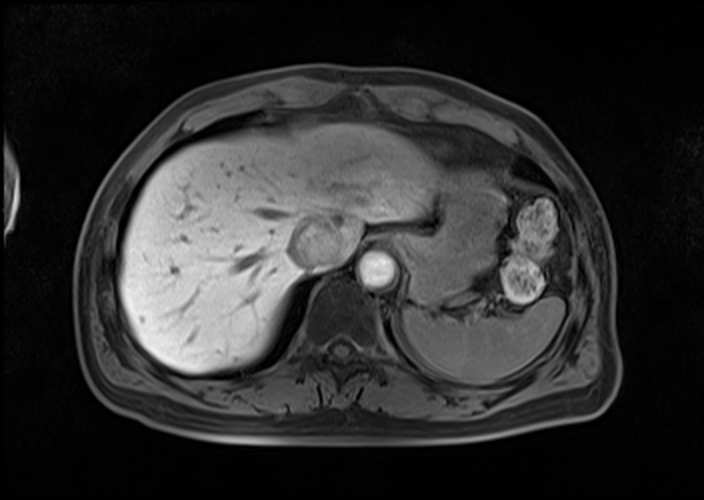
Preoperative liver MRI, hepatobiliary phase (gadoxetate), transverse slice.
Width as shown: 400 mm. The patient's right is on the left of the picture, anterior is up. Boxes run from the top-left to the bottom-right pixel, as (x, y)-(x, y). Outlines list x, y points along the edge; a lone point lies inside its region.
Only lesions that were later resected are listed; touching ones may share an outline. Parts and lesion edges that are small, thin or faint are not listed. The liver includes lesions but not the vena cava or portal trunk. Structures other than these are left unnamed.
Located structures:
- Liver: (120, 124)-(439, 371)
- Spleen: (404, 298)-(565, 379)
- Hepatic lesion: (294, 194)-(371, 265); 51 mm across on this slice